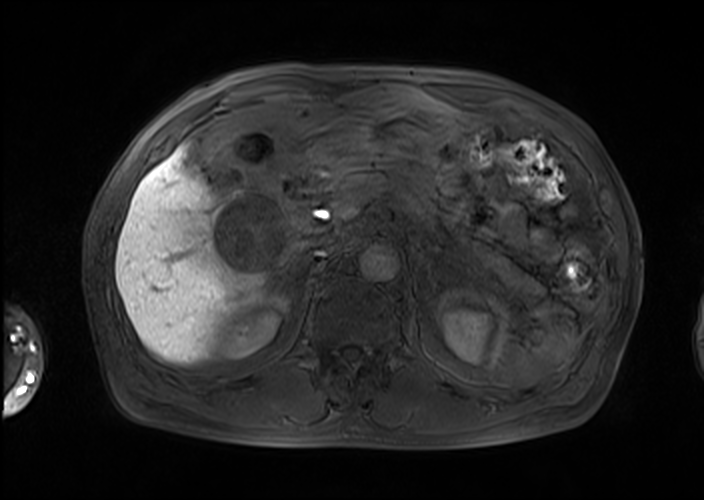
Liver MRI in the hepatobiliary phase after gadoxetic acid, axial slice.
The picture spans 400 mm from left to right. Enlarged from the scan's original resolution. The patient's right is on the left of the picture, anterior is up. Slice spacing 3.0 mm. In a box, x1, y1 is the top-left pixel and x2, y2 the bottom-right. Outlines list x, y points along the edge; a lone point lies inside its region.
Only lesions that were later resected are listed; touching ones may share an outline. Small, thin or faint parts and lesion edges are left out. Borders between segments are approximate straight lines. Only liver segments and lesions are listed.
Findings:
- Segment V: (172, 226)
- Segment VI: (175, 315)
- Hepatic lesion: x1=214 y1=198 x2=285 y2=273; lying in segment V; longest diameter 45 mm here; hypointense relative to the liver